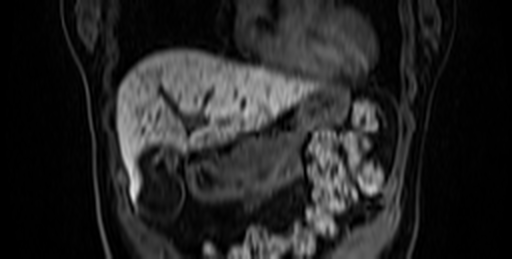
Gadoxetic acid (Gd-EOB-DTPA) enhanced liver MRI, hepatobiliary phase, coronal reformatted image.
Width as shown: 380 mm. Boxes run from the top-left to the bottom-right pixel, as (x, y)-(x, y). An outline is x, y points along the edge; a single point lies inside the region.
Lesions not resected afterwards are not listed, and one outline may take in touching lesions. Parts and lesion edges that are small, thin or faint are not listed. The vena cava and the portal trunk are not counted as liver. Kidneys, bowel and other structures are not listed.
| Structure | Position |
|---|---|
| liver | outline (163, 49) (200, 49) (235, 66) (263, 66) (291, 78) (318, 78) (323, 85) (252, 131) (236, 131) (218, 143) (191, 143) (192, 132) (207, 127) (210, 116) (185, 114) (182, 143) (145, 143) (135, 153) (133, 167) (141, 183) (131, 188) (134, 177) (122, 155) (118, 134) (118, 91) (138, 62) |